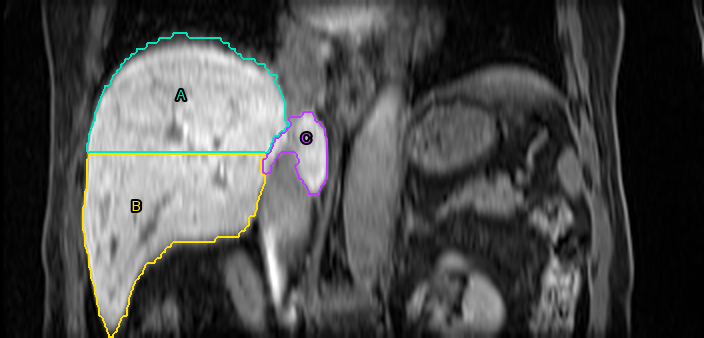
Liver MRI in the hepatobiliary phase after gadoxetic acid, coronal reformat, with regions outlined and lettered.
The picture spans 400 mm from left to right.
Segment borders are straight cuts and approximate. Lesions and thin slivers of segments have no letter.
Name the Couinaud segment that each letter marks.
A: Couinaud segment VIII
B: Couinaud segment V
C: Couinaud segment I